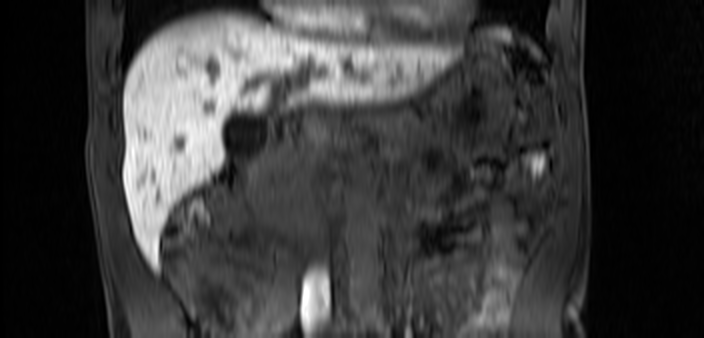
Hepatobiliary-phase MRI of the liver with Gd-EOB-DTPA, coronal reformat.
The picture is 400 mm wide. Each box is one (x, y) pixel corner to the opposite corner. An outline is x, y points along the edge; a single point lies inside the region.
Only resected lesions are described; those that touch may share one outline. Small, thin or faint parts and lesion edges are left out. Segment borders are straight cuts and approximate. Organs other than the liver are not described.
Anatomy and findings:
- Segment II: outline 313,42 440,42 443,48 455,48 455,56 446,68 435,73 429,83 421,83 412,94 292,94 293,90 302,90 310,83 308,70
- Segment III: outline 291,95 401,95 401,98 369,99 366,105 329,105 326,99 319,99 316,105 291,105
- Segment IV: outline 267,26 271,32 288,32 291,37 306,37 311,43 311,61 307,73 283,73 280,78 269,78 265,104 260,110 254,110 254,101 260,93 260,80 264,72
- Segment V: outline 124,111 229,111 221,128 221,167 200,184 185,189 169,207 159,233 156,274 138,246 126,199
- Segment VIII: outline 192,11 241,11 243,16 252,16 265,27 263,72 253,110 250,105 244,110 124,110 124,85 140,48 163,26 190,16